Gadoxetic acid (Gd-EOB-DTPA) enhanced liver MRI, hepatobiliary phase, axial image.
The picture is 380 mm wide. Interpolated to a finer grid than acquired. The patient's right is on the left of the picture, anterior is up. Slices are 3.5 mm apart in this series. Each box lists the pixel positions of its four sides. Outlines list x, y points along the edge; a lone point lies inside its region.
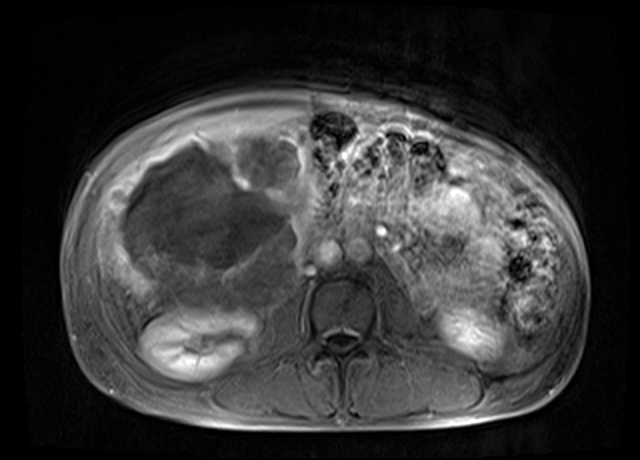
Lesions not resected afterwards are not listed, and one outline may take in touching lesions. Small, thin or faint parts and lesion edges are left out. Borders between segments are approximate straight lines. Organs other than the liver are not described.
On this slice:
- Segment V (right anterior section, inferior): outline (252, 106) (299, 106) (313, 110) (274, 123) (269, 128) (274, 132) (291, 132) (292, 136) (301, 138) (313, 156) (315, 205) (309, 231) (104, 211) (116, 180) (132, 167) (152, 142) (180, 128) (199, 124) (212, 114)
- Segment VI (right posterior section, inferior): outline (104, 212) (309, 232) (307, 271) (289, 295) (261, 313) (198, 315) (156, 307) (148, 303) (139, 291) (120, 283) (102, 267) (100, 234)
- Liver lesion: outline (238, 134) (277, 134) (299, 148) (315, 205) (297, 285) (257, 309) (168, 307) (106, 237) (102, 216) (124, 209) (110, 194) (133, 190) (184, 140) (231, 148); located in segments V and VI; measuring 129 mm on this slice; hypointense to the surrounding liver